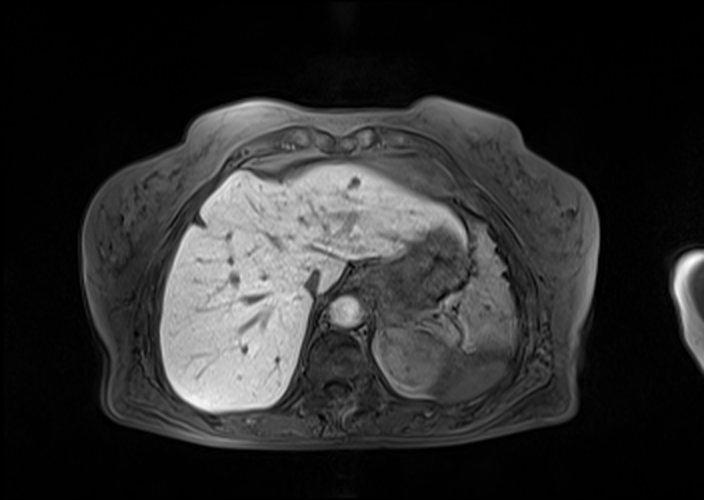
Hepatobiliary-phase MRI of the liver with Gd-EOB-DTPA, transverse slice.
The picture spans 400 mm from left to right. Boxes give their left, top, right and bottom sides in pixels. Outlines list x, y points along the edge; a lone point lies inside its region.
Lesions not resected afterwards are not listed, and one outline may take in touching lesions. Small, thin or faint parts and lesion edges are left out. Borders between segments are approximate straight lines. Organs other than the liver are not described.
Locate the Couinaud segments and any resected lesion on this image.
Segment 1 occupies outline (320, 252) (322, 254) (327, 254) (328, 256) (333, 256) (338, 260) (345, 260) (345, 267) (343, 268) (341, 275) (337, 278) (337, 281) (323, 293) (318, 293) (320, 270) (314, 269) (314, 258). Segment 2 lies at outline (336, 164) (353, 164) (377, 172) (403, 186) (418, 200) (445, 206) (461, 224) (465, 235) (453, 229) (426, 229) (421, 237) (400, 241) (401, 247) (395, 253) (378, 253) (363, 259) (344, 259) (335, 251) (328, 251) (318, 168). Segment 4 is seen at outline (314, 166) (319, 176) (327, 251) (320, 251) (313, 261) (214, 195) (216, 188) (234, 170) (251, 172) (258, 180) (287, 182). Segment 7 is seen at outline (300, 282) (307, 282) (311, 307) (299, 344) (297, 365) (289, 374) (291, 381) (285, 393) (277, 401) (255, 409) (212, 411) (186, 401) (176, 391) (166, 375) (160, 351) (162, 330). Segment 8 occupies outline (210, 194) (277, 236) (282, 244) (309, 258) (313, 269) (305, 281) (160, 331) (162, 296) (178, 240) (190, 224) (206, 229) (198, 212).